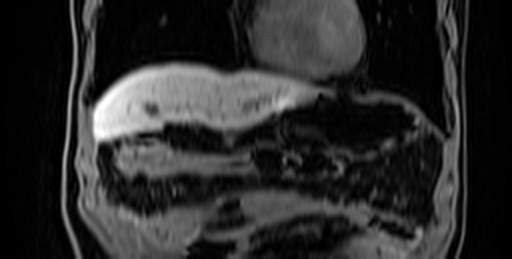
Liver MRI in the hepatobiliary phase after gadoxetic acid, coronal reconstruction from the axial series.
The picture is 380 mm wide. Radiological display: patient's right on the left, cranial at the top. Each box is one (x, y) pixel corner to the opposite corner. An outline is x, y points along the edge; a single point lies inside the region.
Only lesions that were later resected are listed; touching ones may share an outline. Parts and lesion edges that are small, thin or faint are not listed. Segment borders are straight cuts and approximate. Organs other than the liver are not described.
Couinaud segment II lies at outline 210,69 213,73 280,73 283,77 294,77 297,81 304,81 315,89 325,91 319,92 312,100 301,100 299,104 287,104 285,108 280,109 200,108 208,87. Couinaud segment III is seen at outline 200,109 278,109 279,112 271,112 263,120 247,124 245,128 210,128 208,124 198,120. Couinaud segment IV lies at outline 150,65 203,65 209,69 197,120 165,120 161,128 145,128 142,133 120,133 118,137 102,137 101,140 95,137 94,110 104,94 129,73 148,69. The lesion lies at outline 147,101 157,102 159,106 159,116 148,116 148,114 144,112 144,106, lying in Couinaud segment IV, longest diameter 14 mm here, darker than the surrounding parenchyma.